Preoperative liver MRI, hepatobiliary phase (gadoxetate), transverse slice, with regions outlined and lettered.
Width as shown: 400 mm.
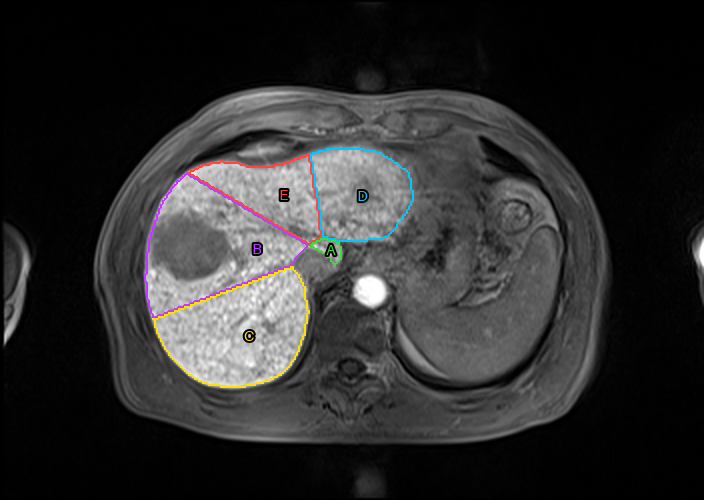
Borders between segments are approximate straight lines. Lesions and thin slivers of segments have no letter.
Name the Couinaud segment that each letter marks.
A: segment I
B: segment VIII
C: segment VII
D: segment II
E: segment IV